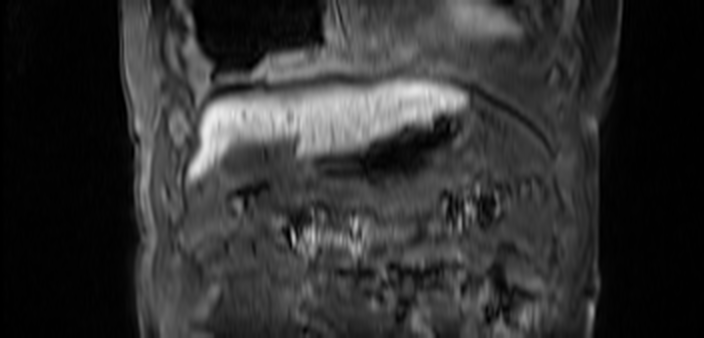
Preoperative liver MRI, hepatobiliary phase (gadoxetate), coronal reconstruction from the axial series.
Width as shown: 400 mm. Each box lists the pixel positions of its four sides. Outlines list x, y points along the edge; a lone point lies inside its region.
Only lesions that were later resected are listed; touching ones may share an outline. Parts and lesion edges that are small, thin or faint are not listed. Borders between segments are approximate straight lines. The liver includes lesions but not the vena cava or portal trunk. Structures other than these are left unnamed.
The liver is seen at outline (399, 79) (407, 85) (413, 79) (449, 85) (461, 91) (465, 104) (437, 110) (429, 120) (413, 120) (348, 152) (299, 152) (296, 136) (230, 142) (219, 157) (192, 172) (202, 151) (204, 117) (215, 100) (374, 90).
No resected lesion lies on this slice.